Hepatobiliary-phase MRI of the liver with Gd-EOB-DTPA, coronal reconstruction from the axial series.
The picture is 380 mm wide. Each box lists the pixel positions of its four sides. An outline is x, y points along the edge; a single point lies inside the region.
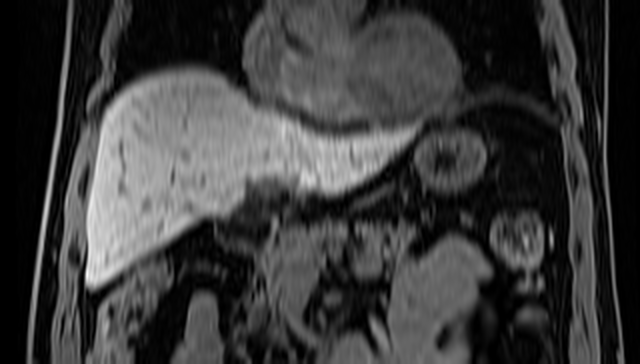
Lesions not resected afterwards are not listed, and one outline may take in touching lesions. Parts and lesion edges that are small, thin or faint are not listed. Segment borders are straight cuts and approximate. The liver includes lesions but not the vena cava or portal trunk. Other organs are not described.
On this slice:
- Liver: outline (181, 66) (216, 71) (251, 106) (274, 111) (321, 137) (350, 137) (353, 131) (387, 131) (389, 126) (419, 130) (390, 161) (340, 196) (293, 191) (280, 176) (249, 181) (227, 216) (195, 216) (168, 242) (151, 247) (93, 287) (86, 281) (86, 218) (102, 122) (127, 86)
No lesion that was later resected is cut by this slice.